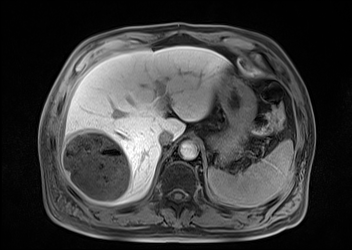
Hepatobiliary-phase MRI of the liver with Gd-EOB-DTPA, axial image.
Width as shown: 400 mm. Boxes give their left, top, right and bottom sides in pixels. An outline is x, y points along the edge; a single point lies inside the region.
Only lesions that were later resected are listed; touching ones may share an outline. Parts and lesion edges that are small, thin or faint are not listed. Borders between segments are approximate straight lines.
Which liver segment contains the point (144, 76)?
Couinaud segment IV.
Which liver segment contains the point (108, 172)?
Couinaud segment VII.
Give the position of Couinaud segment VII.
left=61, top=141, right=160, bottom=205.
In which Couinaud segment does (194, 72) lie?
Couinaud segment II.
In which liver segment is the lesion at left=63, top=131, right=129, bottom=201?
Couinaud segment VII.
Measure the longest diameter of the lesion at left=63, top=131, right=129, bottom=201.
About 90 mm.
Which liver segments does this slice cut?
Couinaud segments I, II, IV, VII and VIII.
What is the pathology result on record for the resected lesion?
Solitary necrotic nodules of the liver.